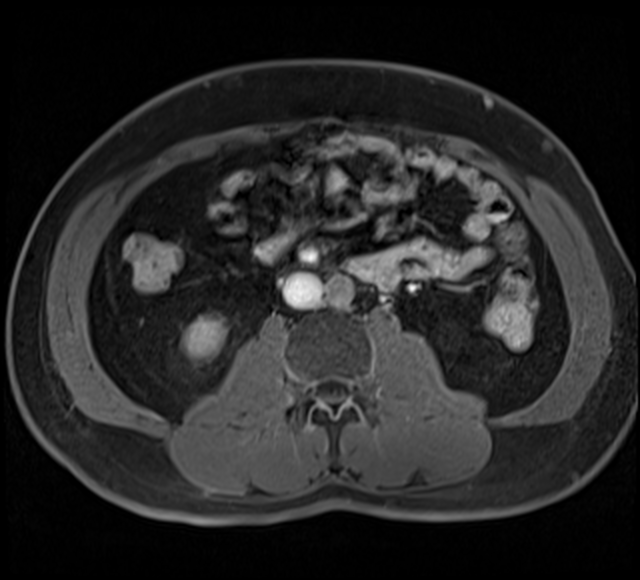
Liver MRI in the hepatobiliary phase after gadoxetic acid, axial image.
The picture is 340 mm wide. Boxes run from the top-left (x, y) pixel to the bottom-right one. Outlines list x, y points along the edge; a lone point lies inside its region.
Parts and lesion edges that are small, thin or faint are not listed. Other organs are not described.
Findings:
- Right back muscle group (paraspinal): outline 274,420 292,438 306,428 323,432 321,469 297,491 264,491 250,481 241,493 224,493 190,479 174,459 172,438 180,426 261,434
- Left back muscle group (paraspinal): outline 438,414 465,416 487,432 489,455 475,471 445,483 430,483 416,469 405,485 372,485 348,465 344,434 350,426 375,428 380,420 391,422 402,416 431,420